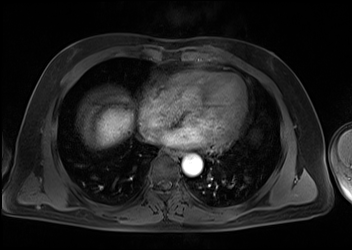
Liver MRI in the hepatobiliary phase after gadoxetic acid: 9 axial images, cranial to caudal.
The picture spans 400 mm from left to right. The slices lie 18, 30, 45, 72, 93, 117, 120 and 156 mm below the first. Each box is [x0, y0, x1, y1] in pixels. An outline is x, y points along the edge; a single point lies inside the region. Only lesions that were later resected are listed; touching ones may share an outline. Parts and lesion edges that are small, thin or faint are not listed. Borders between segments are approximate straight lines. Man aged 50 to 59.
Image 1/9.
Cuts Couinaud segment VIII.
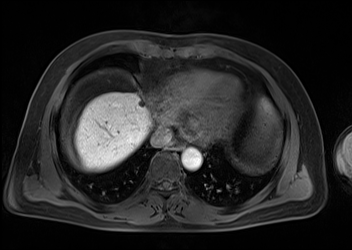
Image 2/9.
Cuts Couinaud segments IV, VII and VIII.
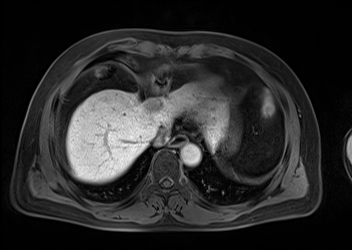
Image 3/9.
Cuts Couinaud segments II, IV, VII and VIII. Lesion at [144, 97, 163, 111], in Couinaud segments II and IV, longest diameter 23 mm here, hypointense relative to the liver.
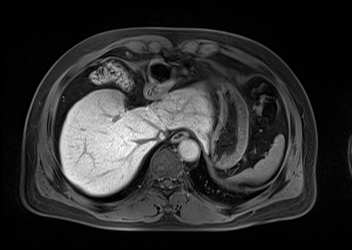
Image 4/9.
Cuts Couinaud segments III, IV, VII and VIII.
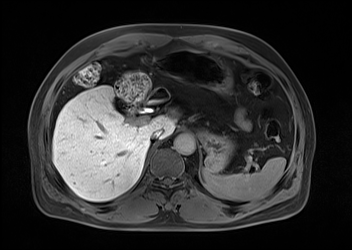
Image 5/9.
Cuts Couinaud segments I, V and VI.
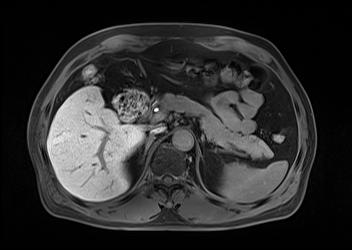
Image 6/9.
Cuts Couinaud segments V and VI.
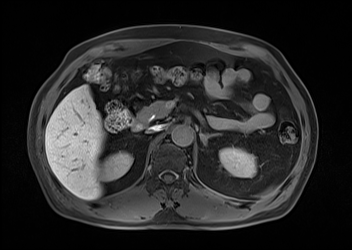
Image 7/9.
Cuts Couinaud segments V and VI.
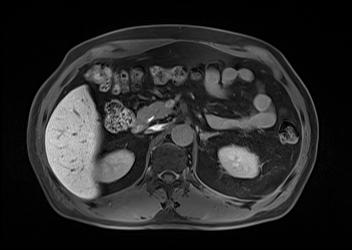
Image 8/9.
Cuts Couinaud segments V and VI.
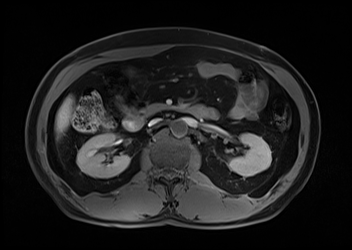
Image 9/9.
Cuts the liver.
Impression: lesion in Couinaud segment IV, partly also Couinaud segment II, up to 23 mm across; later resected. Pathology result on record: hepatocellular carcinoma. Non-tumoral liver on pathology: fibrosis or cirrhosis.